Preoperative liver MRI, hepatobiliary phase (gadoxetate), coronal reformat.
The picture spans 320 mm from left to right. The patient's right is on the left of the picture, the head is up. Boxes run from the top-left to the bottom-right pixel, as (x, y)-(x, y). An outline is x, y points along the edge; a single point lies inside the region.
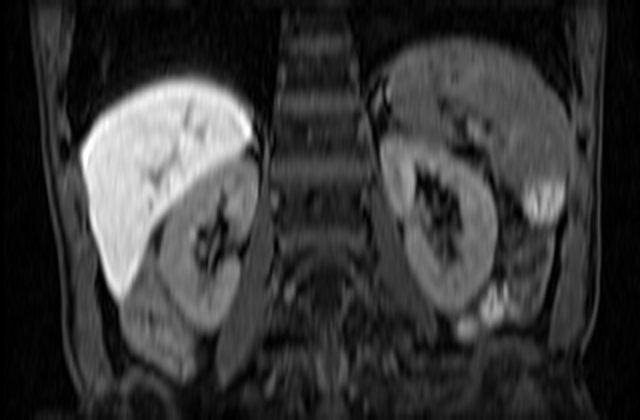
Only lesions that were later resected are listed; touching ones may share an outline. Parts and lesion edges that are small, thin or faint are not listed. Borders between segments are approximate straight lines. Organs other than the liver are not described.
Located structures:
- Segment VI (right posterior section, inferior): outline (88, 139) (247, 140) (240, 153) (233, 153) (220, 167) (209, 167) (178, 202) (169, 204) (159, 229) (149, 232) (139, 271) (124, 300) (114, 299) (90, 222) (88, 183) (80, 159) (80, 148)
- Segment VII (right posterior section, superior): (88, 77)-(251, 139)
No resected lesion lies on this slice.